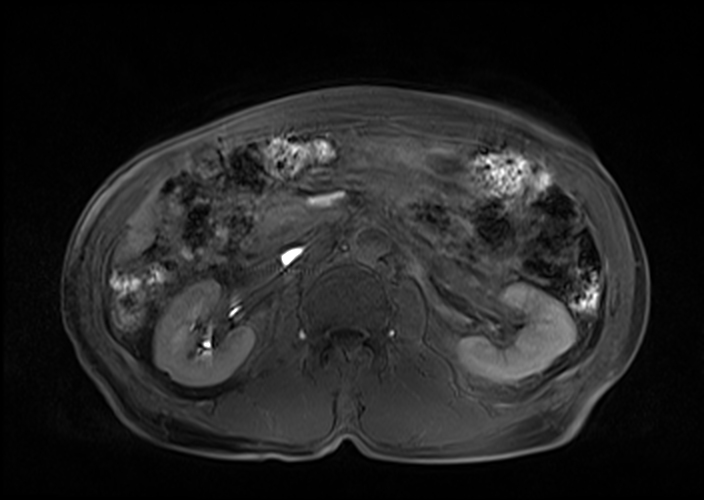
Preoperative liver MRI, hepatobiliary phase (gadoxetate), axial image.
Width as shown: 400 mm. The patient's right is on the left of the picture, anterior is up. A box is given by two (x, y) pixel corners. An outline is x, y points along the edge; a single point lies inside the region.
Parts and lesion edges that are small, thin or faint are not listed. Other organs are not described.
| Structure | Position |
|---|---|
| right paraspinal muscle group | (216, 366)-(339, 441) |
| left paraspinal muscle group | (354, 366)-(489, 445) |